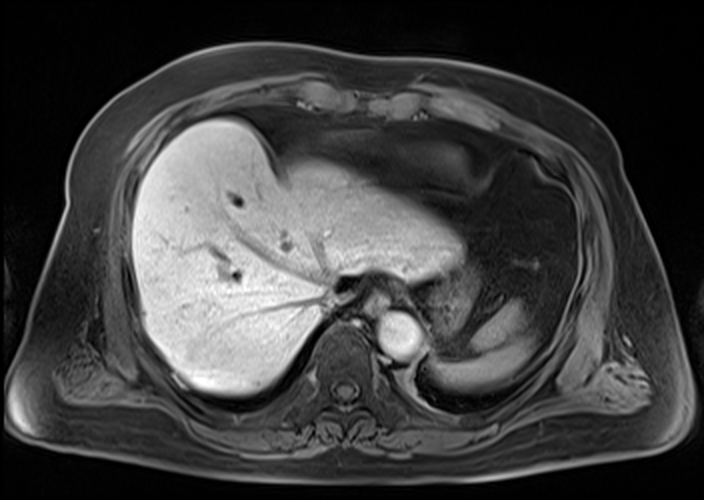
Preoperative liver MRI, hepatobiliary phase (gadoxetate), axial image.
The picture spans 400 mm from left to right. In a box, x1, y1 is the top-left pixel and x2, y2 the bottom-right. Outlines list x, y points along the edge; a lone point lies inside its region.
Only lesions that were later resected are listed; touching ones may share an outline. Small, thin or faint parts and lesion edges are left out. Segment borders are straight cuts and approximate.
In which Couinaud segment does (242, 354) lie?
Segment VII (right posterior section, superior).
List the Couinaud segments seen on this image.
Segments II, IV, VII and VIII.
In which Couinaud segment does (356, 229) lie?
Segment II (left lateral section, superior).
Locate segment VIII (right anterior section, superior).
Outline 138,192 319,276 325,280 325,305 284,305 148,329 142,315 132,259 132,224.
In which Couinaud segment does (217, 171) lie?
Segment IV (left medial section).